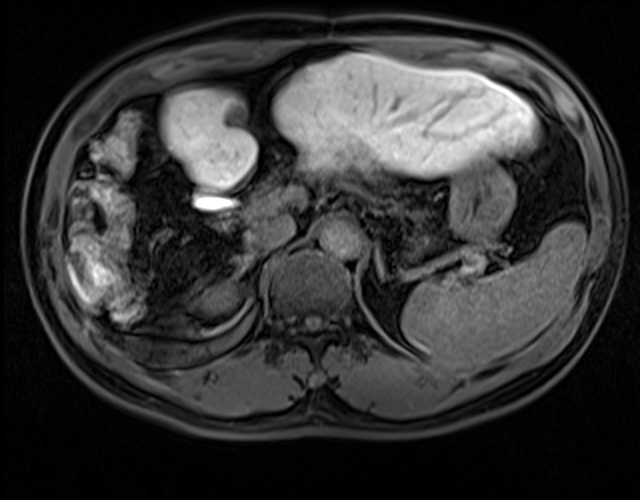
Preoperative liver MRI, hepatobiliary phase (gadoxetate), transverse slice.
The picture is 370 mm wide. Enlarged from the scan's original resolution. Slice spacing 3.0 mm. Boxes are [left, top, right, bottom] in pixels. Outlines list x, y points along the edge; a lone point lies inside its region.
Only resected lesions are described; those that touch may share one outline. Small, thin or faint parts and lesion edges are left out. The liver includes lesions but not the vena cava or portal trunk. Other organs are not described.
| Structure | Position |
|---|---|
| liver | outline 200,90 231,94 245,106 249,123 241,131 255,142 255,161 229,185 198,181 188,162 170,141 166,123 170,100 and outline 346,54 379,56 420,70 459,70 477,74 505,88 529,108 533,116 531,131 513,145 488,149 459,167 439,173 412,173 363,153 348,155 331,167 312,167 308,165 300,144 282,131 276,119 276,100 306,68 |
| spleen | outline 564,224 573,224 583,230 577,273 563,303 531,335 473,361 440,357 408,335 404,312 410,298 422,288 473,284 474,280 489,280 517,268 540,249 550,232 |
| focal liver lesion | outline 232,100 241,102 243,111 249,120 247,127 243,129 226,129 222,125 222,110; measuring 18 mm on this slice; hypointense relative to the liver |